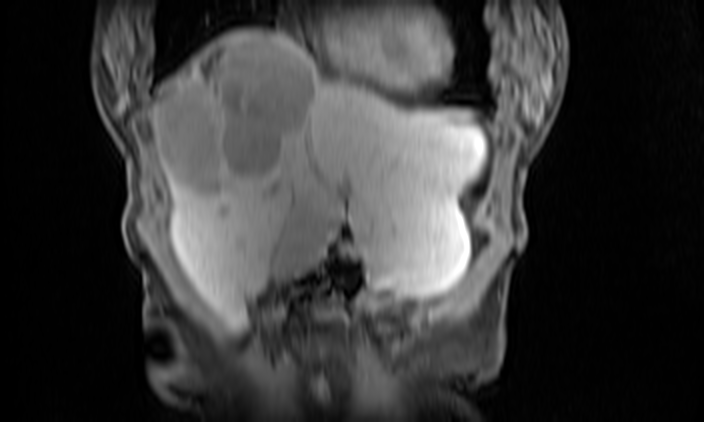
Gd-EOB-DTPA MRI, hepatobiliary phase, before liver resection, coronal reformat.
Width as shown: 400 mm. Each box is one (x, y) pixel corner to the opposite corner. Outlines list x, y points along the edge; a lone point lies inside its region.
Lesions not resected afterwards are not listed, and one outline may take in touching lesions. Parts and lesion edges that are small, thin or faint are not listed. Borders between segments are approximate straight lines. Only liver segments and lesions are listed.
Findings:
- S2: (433, 147)
- S3: (416, 242)
- S4: (355, 121)
- S5: (226, 266)
- S8: (240, 130)
- Focal liver lesion: (150, 26) to (319, 205); in S8; 110 mm across on this slice